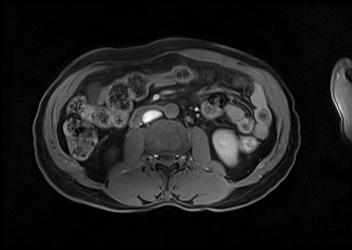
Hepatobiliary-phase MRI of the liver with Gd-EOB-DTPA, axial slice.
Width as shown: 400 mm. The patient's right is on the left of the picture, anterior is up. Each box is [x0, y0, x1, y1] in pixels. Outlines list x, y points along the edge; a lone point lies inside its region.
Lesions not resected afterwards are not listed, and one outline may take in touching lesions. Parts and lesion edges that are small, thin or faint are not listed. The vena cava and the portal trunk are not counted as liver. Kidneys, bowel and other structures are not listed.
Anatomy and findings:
- Right back muscle group (paraspinal): [108, 171, 160, 203]
- Left back muscle group (paraspinal): [170, 169, 225, 204]